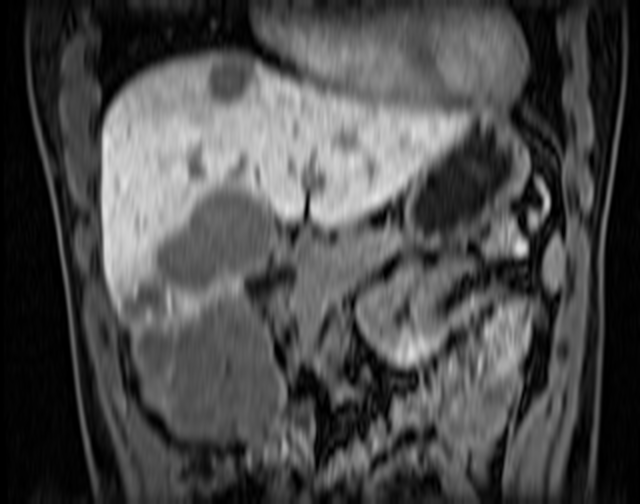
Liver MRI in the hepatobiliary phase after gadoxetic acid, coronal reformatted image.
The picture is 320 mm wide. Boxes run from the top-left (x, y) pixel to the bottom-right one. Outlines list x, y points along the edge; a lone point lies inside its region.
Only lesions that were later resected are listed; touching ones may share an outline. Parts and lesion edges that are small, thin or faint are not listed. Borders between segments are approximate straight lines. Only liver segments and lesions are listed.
{"segment II": "(324, 98) to (465, 182)", "segment III": "(310, 182) to (403, 223)", "segment IV": "outline 242,50 287,84 326,91 333,99 331,145 323,173 301,176 300,216 279,216 276,209 269,216 268,204 250,188 248,85", "segment V": "(102, 188) to (285, 447)", "segment VIII": "(102, 49) to (249, 188)", "focal liver lesion 1": "(114, 182) to (285, 447); located in segment V; longest diameter 134 mm here; hypointense to the surrounding liver", "focal liver lesion 2": "(206, 49) to (259, 104); lying in segment VIII; 33 mm across on this slice; hypointense to the surrounding liver"}